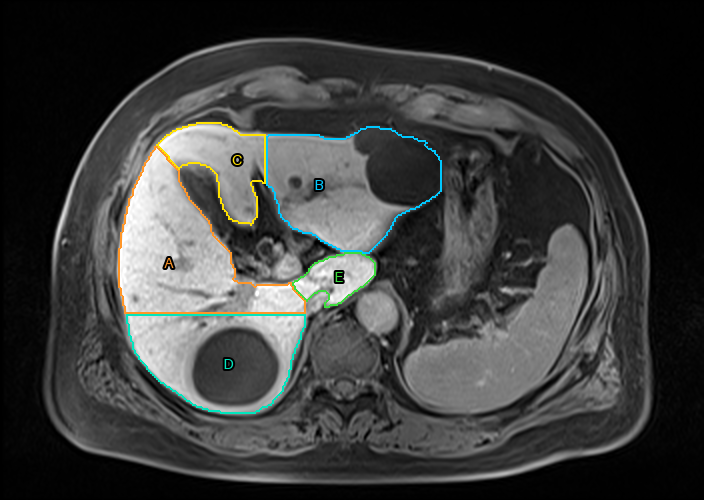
Liver MRI in the hepatobiliary phase after gadoxetic acid, axial image, with regions outlined and lettered.
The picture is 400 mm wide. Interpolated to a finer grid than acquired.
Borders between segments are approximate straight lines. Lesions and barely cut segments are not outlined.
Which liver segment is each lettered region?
A: segment V (right anterior section, inferior)
B: segment III (left lateral section, inferior)
C: segment IV (left medial section)
D: segment VI (right posterior section, inferior)
E: segment I (caudate lobe)